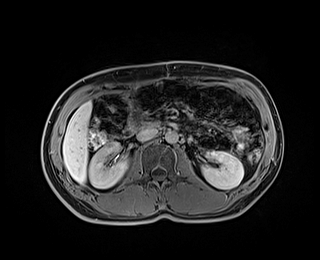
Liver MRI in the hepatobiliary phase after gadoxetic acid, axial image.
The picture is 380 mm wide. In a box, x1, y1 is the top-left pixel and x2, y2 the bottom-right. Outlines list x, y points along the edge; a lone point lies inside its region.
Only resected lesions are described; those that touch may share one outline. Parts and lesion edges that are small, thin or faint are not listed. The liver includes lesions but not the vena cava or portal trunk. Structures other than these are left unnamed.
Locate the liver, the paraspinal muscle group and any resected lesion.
The liver occupies outline 89,100 91,100 92,102 87,125 88,156 85,171 86,180 84,183 79,183 70,175 66,168 63,157 63,144 71,118 81,105 85,104. The right paraspinal muscle group occupies outline 134,186 140,186 143,190 153,188 157,192 158,195 154,208 150,213 117,213 105,209 98,202 99,196 115,195. The left paraspinal muscle group lies at outline 179,184 190,185 202,191 223,194 225,195 224,203 215,209 204,212 175,210 168,204 164,194 167,188 175,188.
This slice passes through no resected lesion.